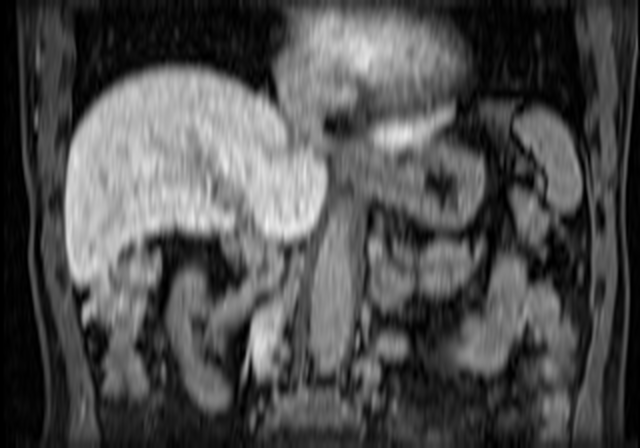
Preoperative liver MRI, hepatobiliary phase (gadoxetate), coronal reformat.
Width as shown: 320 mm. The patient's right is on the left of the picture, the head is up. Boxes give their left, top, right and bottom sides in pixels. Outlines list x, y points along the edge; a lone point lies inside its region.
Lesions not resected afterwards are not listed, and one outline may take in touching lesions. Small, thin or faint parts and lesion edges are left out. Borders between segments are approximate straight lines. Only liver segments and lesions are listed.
Segment I (caudate lobe): left=250, top=146, right=329, bottom=244. Segment II (left lateral section, superior) occupies left=370, top=119, right=449, bottom=153. Segment V (right anterior section, inferior) occupies left=64, top=189, right=233, bottom=286. Segment VIII (right anterior section, superior) occupies left=64, top=63, right=277, bottom=188.
This slice passes through no resected lesion.